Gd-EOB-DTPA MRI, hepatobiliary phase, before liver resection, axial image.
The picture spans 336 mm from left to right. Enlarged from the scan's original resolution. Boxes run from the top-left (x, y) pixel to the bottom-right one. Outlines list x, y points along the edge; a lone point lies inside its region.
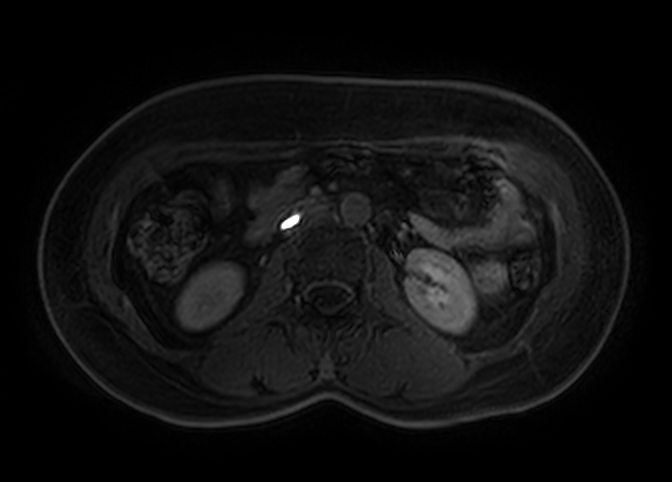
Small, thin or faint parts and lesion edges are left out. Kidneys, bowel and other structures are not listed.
The right paraspinal musculature lies at (198, 328) to (321, 395). Left paraspinal musculature: (338, 328) to (465, 399).